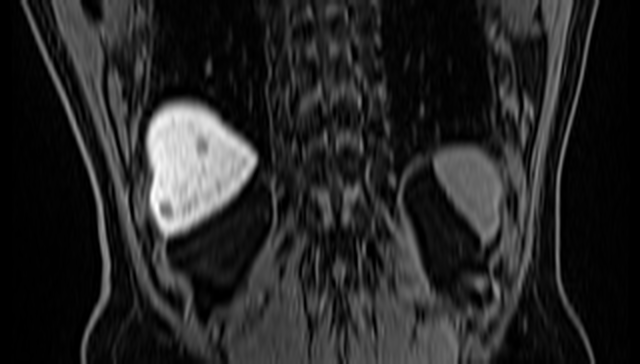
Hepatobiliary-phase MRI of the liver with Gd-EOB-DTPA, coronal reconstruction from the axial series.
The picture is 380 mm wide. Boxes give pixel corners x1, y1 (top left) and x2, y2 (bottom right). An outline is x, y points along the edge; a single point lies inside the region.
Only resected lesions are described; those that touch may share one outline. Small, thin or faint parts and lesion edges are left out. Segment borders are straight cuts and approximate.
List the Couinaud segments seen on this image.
Segments VI and VII.
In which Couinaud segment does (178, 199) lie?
Segment VI.
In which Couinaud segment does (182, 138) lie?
Segment VII.